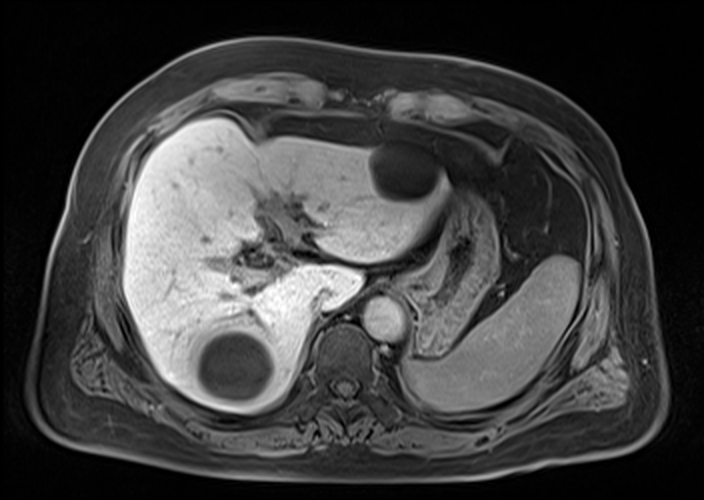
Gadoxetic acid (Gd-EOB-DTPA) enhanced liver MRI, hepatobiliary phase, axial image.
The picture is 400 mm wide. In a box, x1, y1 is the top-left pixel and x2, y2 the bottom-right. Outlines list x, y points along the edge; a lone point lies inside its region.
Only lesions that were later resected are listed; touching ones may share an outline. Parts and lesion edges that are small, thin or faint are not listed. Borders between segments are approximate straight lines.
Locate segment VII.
x1=134 y1=308 x2=309 y2=411.
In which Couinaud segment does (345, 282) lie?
Segment I.
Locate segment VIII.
Outline 140,170 145,170 265,248 284,266 293,268 299,281 313,294 309,307 276,307 134,323 124,295 124,236 128,204.
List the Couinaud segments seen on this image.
Segments I, II, IV, VII and VIII.
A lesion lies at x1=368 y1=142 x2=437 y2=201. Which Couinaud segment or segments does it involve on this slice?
Segment II.